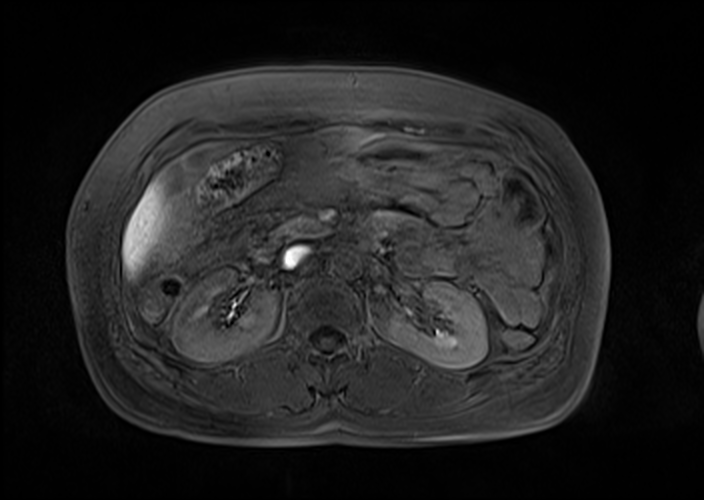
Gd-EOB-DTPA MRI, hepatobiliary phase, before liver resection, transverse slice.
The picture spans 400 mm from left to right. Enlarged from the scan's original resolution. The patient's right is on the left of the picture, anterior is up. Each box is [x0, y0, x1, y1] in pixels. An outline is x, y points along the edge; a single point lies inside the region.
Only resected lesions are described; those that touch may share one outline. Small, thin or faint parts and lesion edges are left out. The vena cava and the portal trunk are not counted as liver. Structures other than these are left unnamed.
The liver lies at outline 160,176 163,178 163,197 167,202 167,223 161,228 147,255 135,271 130,273 124,267 126,228 138,202 152,182. The right paraspinal muscle group (erector spinae) lies at (272, 383). Left paraspinal muscle group (erector spinae): (387, 384).